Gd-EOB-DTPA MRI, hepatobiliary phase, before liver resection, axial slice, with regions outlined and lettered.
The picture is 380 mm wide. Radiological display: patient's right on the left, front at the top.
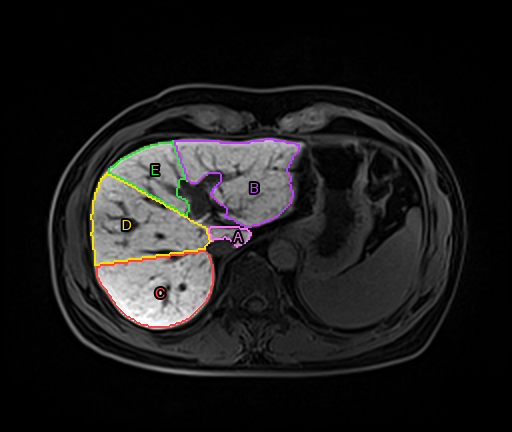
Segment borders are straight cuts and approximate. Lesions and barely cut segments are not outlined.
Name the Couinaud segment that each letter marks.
A: segment I (caudate lobe)
B: segment III (left lateral section, inferior)
C: segment VII (right posterior section, superior)
D: segment VIII (right anterior section, superior)
E: segment IV (left medial section)